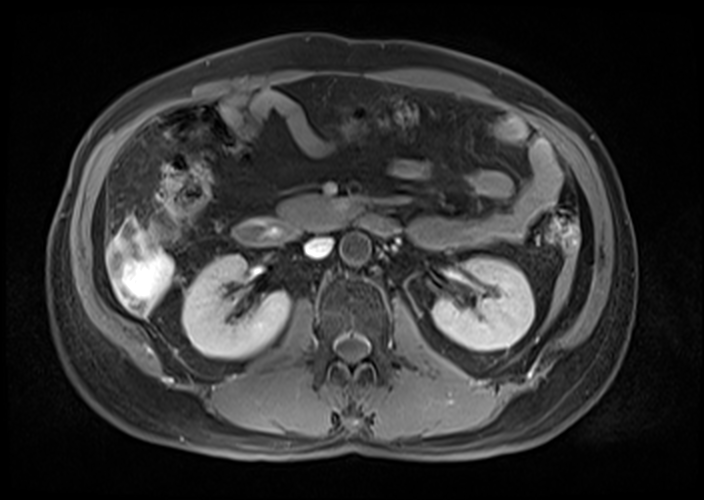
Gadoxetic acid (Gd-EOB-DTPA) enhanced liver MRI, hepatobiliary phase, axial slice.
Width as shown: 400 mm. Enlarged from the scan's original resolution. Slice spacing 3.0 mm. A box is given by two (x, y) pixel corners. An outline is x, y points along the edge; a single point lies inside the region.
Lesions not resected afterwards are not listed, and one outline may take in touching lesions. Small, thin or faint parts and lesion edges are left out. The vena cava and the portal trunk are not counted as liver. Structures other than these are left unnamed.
The liver occupies outline (152, 212) (155, 219) (165, 222) (165, 227) (173, 234) (173, 239) (159, 242) (173, 256) (171, 281) (149, 308) (147, 319) (138, 319) (128, 315) (116, 297) (106, 265) (106, 244) (122, 218) (135, 216) (141, 229) (147, 230). The spleen is seen at outline (568, 256) (575, 258) (575, 265) (571, 270) (571, 279) (567, 286) (565, 301) (555, 315) (550, 315) (548, 310) (554, 303) (556, 286) (564, 267) (564, 260). The right paraspinal musculature is seen at outline (258, 382) (297, 382) (318, 392) (322, 386) (335, 386) (345, 392) (345, 405) (339, 413) (331, 414) (323, 433) (304, 437) (301, 433) (236, 425) (210, 403) (212, 390) (216, 388). The left paraspinal musculature is seen at outline (392, 382) (407, 382) (410, 388) (424, 392) (489, 396) (493, 400) (491, 415) (477, 427) (449, 435) (378, 439) (372, 435) (374, 418) (371, 415) (364, 417) (356, 400) (358, 392) (370, 388) (389, 390). The hepatic lesion lies at outline (152, 212) (155, 219) (165, 222) (165, 227) (173, 234) (173, 239) (159, 242) (173, 256) (171, 281) (149, 308) (147, 319) (138, 319) (128, 315) (116, 297) (106, 265) (106, 244) (122, 218) (135, 216) (141, 229) (147, 230), 60 mm across on this slice.